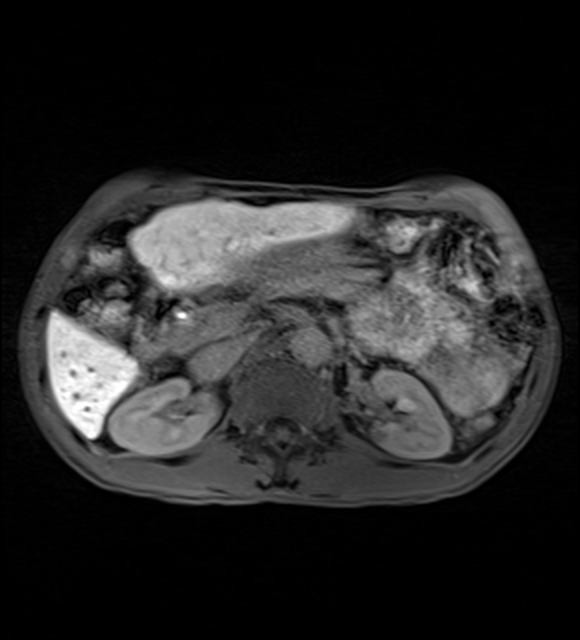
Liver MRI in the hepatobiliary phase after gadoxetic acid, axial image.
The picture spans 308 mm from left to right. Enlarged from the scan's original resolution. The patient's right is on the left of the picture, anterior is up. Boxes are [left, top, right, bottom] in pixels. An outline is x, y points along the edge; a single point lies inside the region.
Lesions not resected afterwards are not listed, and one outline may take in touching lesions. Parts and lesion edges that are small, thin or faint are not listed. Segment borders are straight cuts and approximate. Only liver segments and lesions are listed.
Segment III: [132, 202, 351, 285]. Segment V occupies [48, 312, 135, 379]. Segment VI occupies [52, 370, 135, 437].